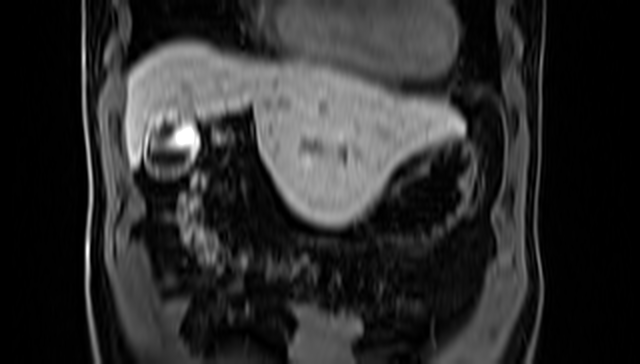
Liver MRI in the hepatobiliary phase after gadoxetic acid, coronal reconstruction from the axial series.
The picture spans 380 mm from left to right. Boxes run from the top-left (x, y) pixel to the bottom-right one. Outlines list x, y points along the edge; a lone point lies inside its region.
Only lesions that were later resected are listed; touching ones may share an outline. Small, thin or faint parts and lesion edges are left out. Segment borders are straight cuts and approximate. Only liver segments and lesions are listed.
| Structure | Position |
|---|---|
| segment 2 | (316, 88) |
| segment 3 | (328, 165) |
| segment 4 | (184, 78) |
This slice passes through no resected lesion.